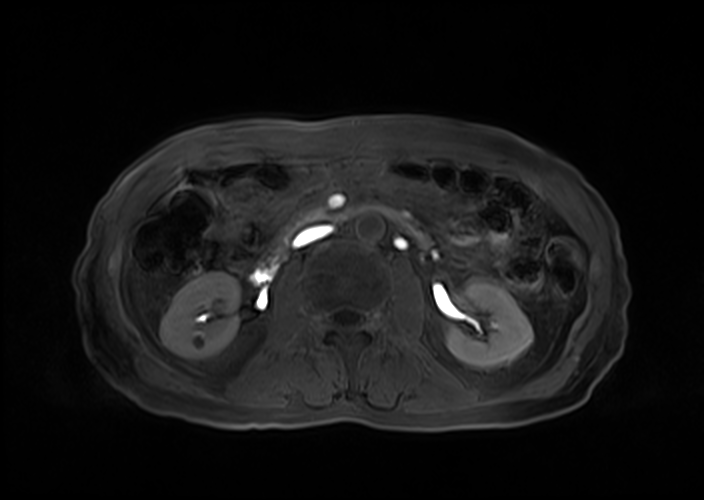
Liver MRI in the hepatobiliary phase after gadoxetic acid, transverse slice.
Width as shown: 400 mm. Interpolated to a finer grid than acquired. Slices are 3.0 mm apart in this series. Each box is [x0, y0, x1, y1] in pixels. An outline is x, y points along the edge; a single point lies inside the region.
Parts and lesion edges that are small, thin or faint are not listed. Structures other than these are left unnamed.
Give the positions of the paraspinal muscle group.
Right paraspinal muscle group: (319, 379). The left paraspinal muscle group lies at (386, 377).